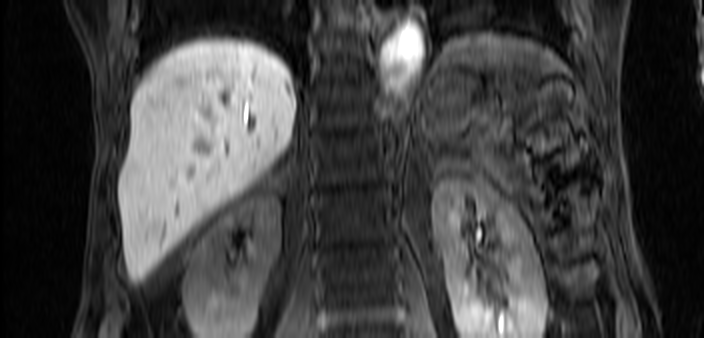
Hepatobiliary-phase MRI of the liver with Gd-EOB-DTPA, coronal reconstruction from the axial series.
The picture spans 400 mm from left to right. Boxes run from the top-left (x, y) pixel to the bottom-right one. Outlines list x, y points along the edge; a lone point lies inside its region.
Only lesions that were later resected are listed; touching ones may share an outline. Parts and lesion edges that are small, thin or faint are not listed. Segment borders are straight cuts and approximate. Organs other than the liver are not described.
{"segment 6": "outline 130,132 293,135 276,163 232,200 215,205 210,216 202,216 150,274 144,279 129,279 118,180", "segment 7": "outline 201,37 236,37 239,42 258,42 261,48 271,48 293,75 291,88 297,96 293,131 130,131 130,101 140,75 152,67 155,58 162,58 172,48 180,48 183,42 198,42"}
This slice passes through no resected lesion.